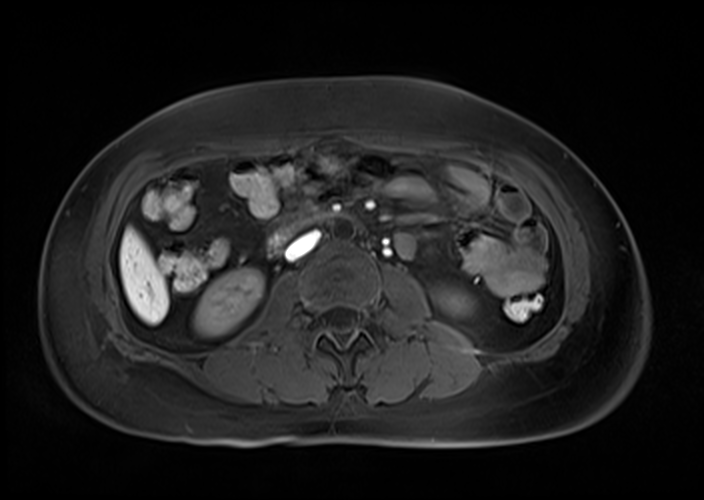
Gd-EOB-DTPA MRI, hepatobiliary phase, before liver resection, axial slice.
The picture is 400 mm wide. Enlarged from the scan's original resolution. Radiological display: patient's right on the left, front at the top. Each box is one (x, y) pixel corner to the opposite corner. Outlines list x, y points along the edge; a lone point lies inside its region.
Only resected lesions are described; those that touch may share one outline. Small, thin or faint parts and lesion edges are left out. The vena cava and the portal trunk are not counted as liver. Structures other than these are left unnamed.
Liver: (120, 224) to (167, 321). The right paraspinal muscle group lies at (208, 336) to (337, 401). The left paraspinal muscle group lies at (358, 342) to (477, 403).
This slice passes through no resected lesion.